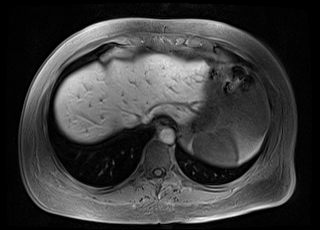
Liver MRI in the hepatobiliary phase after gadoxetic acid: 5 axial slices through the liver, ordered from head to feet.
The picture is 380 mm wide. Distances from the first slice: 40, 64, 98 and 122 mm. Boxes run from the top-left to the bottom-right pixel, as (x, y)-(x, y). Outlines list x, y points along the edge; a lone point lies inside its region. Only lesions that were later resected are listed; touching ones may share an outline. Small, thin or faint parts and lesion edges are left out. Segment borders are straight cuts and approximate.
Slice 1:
Shows segments 2, 4, 7 and 8.
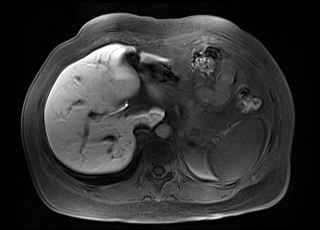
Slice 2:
Shows segments 1, 3, 4, 7 and 8.
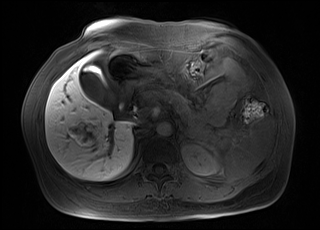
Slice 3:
Shows segments 5 and 6. Focal liver lesion at (68, 122)-(100, 146), located in segment 6, partly also segment 5, 40 mm across on this slice.
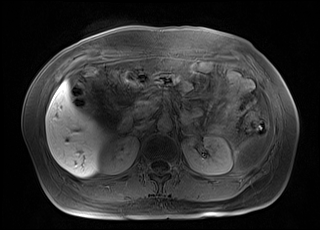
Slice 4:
Shows segments 5 and 6.
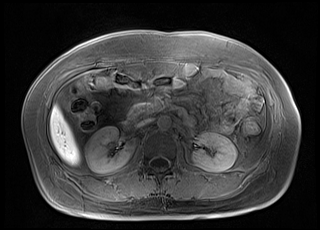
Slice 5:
Shows the liver.
Overall: focal liver lesion in segments 5 and 6, up to 40 mm across; later resected.